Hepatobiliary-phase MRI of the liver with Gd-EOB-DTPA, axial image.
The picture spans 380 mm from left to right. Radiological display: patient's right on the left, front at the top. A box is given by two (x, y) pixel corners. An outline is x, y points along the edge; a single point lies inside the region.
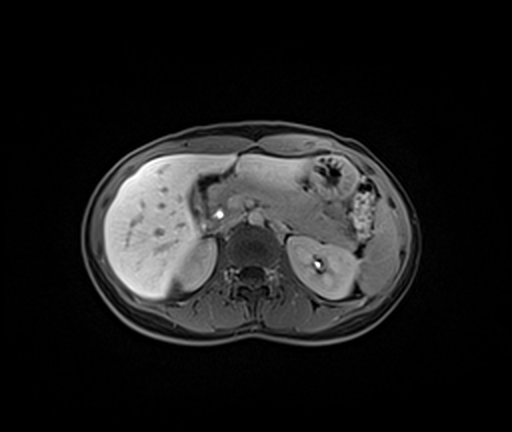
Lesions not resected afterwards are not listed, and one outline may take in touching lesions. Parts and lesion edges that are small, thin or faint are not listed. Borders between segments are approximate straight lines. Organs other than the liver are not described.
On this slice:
- Segment III (left lateral section, inferior): outline (244, 154) (261, 154) (272, 158) (283, 158) (284, 160) (301, 160) (305, 167) (291, 183) (272, 185) (271, 183) (258, 181) (236, 169) (238, 158)
- Segment IV (left medial section): outline (180, 154) (209, 154) (210, 156) (225, 156) (226, 154) (229, 154) (235, 159) (233, 160) (233, 163) (229, 167) (226, 167) (223, 171) (202, 173) (195, 179) (192, 179) (190, 174) (186, 171) (184, 164) (178, 157)
- Segment V (right anterior section, inferior): outline (164, 156) (177, 156) (193, 180) (187, 192) (187, 207) (195, 229) (104, 229) (106, 214) (120, 186) (144, 164)
- Segment VI (right posterior section, inferior): outline (104, 230) (197, 230) (197, 241) (177, 273) (171, 278) (165, 295) (146, 297) (130, 289) (110, 265)